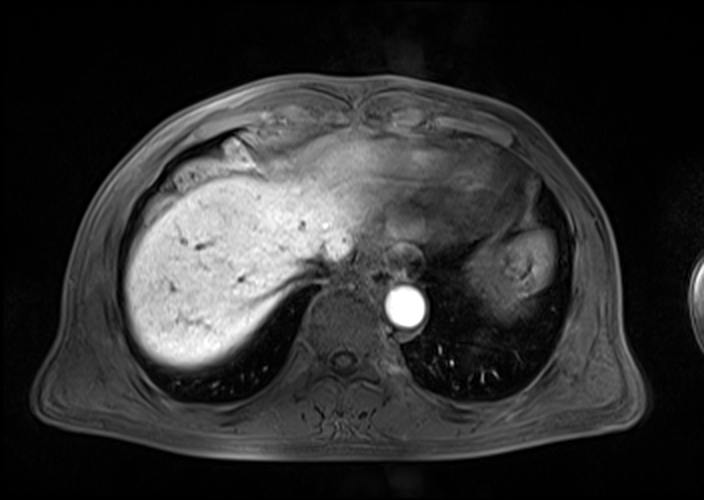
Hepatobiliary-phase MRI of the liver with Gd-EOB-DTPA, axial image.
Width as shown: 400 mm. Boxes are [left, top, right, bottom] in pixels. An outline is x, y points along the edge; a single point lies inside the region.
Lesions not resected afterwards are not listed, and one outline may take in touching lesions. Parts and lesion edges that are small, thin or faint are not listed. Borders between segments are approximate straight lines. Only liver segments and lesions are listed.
Findings:
- Segment 2: (347, 179)
- Segment 4: (281, 215)
- Segment 7: (196, 337)
- Segment 8: (187, 261)
No lesion that was later resected is cut by this slice.